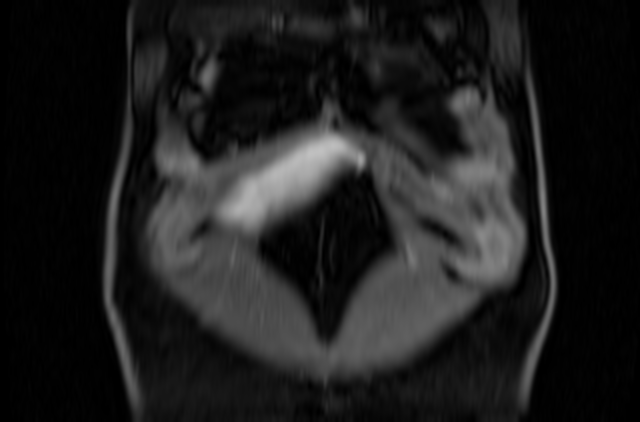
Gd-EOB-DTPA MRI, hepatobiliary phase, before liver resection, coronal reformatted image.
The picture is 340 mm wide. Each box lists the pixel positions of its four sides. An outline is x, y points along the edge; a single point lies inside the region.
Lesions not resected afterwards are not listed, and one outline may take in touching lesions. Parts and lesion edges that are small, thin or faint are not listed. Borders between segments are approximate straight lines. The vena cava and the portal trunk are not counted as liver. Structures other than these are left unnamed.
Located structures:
- Liver: outline (323, 132) (334, 132) (337, 138) (344, 138) (351, 156) (335, 164) (310, 197) (305, 197) (302, 203) (289, 203) (286, 210) (273, 210) (270, 217) (261, 217) (258, 223) (243, 223) (240, 217) (227, 217) (227, 204) (247, 178) (258, 178) (269, 165) (276, 165) (285, 152) (292, 152) (305, 138) (320, 138)
No lesion that was later resected is cut by this slice.